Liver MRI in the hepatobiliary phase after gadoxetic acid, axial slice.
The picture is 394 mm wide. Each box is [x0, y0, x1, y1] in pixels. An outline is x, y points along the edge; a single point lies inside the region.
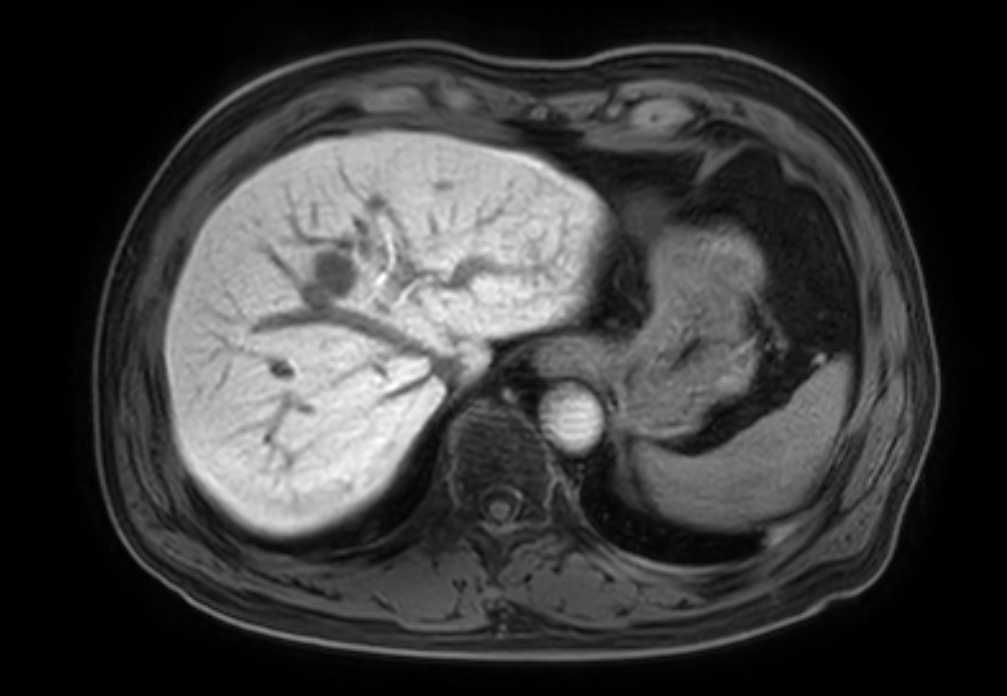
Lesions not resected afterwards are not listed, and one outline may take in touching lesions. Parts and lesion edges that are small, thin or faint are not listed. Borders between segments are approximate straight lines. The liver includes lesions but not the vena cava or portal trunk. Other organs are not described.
{"liver": "outline 388,132 444,133 524,149 600,190 607,231 583,311 564,322 545,322 482,343 492,365 475,379 466,381 467,367 457,354 438,360 429,376 439,379 446,391 379,486 310,524 277,529 255,525 203,496 172,443 164,371 171,288 202,224 256,169 320,140", "spleen": "outline 839,356 851,364 848,400 814,478 791,505 763,517 714,524 668,513 652,497 652,490 644,489 637,452 663,448 671,456 687,459 713,456 779,413 811,374 831,366", "focal liver lesion": "outline 323,251 339,251 356,267 356,283 345,298 330,296 318,282 314,261; located in segment IV; longest diameter 21 mm here; hypointense relative to the liver"}